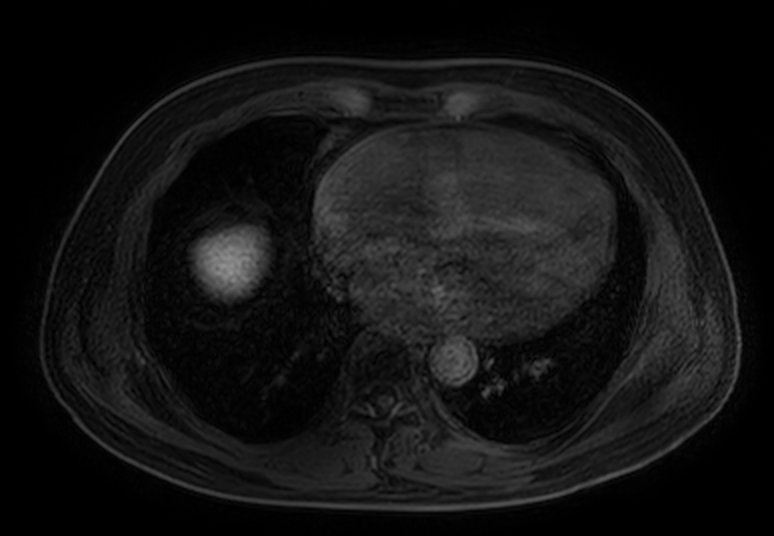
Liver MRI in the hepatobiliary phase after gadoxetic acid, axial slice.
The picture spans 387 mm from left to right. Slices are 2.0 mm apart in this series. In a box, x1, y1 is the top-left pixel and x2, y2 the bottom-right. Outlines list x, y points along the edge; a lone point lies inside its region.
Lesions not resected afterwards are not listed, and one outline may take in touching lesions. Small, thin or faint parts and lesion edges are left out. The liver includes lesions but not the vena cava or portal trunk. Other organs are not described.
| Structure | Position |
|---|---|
| liver | x1=196 y1=218 x2=273 y2=297 |